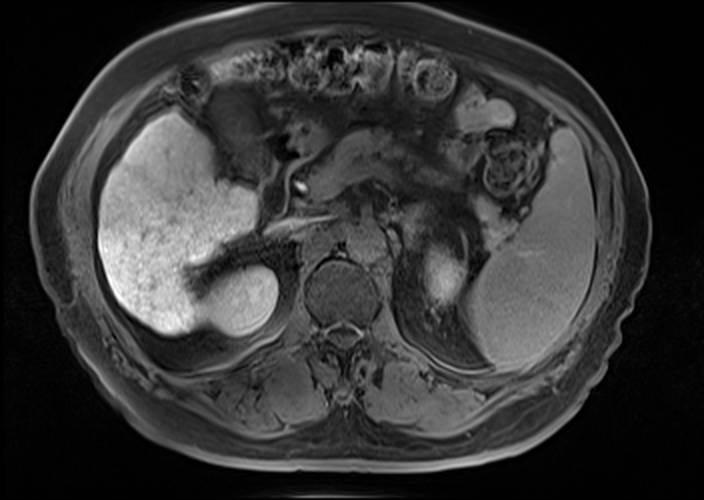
Gd-EOB-DTPA MRI, hepatobiliary phase, before liver resection, transverse slice.
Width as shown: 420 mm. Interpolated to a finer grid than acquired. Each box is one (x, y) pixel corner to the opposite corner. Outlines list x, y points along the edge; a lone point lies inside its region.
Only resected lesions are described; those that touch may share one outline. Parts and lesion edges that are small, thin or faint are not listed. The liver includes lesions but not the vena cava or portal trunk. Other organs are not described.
{"liver": "(98, 114) to (257, 335)", "spleen": "(470, 132) to (593, 363)", "right paraspinal musculature": "(214, 354) to (335, 429)", "left paraspinal musculature": "(350, 360) to (485, 429)"}
No lesion that was later resected is cut by this slice.